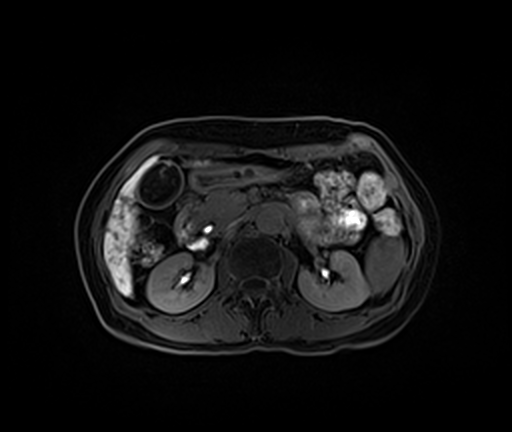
Liver MRI in the hepatobiliary phase after gadoxetic acid, axial slice.
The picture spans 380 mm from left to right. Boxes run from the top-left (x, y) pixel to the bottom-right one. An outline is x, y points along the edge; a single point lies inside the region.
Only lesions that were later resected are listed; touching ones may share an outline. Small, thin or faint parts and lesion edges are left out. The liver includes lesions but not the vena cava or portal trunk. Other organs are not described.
The liver is seen at (104, 178) to (135, 295). The spleen is seen at (366, 240) to (401, 289). Right back muscle group (paraspinal): (148, 304) to (249, 341). The left back muscle group (paraspinal) is seen at (266, 304) to (363, 339).
This slice passes through no resected lesion.